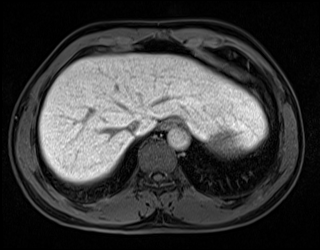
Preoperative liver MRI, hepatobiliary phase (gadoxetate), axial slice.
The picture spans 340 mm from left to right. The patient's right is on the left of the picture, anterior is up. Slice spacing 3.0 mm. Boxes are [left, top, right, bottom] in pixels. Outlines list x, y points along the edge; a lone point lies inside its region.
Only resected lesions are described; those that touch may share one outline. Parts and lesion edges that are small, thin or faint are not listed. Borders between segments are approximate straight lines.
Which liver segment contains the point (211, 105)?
Couinaud segment II.
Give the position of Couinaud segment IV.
Outline 125,54 149,54 146,114 134,114 66,69 70,65 83,58.
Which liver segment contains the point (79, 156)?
Couinaud segment VII.
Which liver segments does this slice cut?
Couinaud segments I, II, IV, VII and VIII.